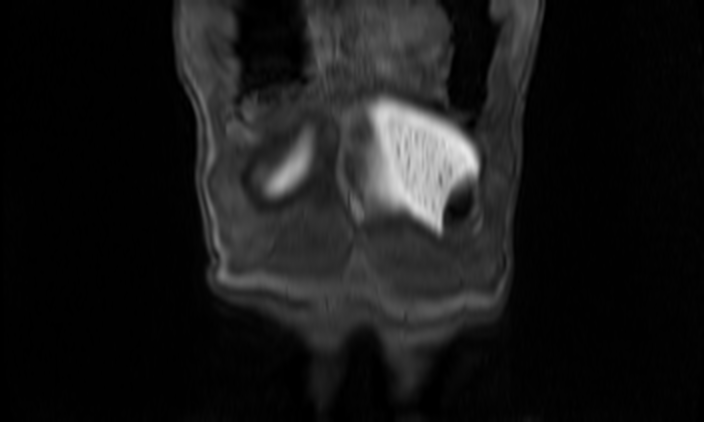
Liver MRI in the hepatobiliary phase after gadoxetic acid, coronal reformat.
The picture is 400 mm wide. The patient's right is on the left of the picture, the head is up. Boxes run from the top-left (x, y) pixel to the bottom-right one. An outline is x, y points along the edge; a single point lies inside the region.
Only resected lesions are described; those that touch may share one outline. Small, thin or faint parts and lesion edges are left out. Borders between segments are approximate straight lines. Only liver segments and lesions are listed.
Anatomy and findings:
- S2: outline 379,95 397,106 427,106 435,116 452,116 453,125 471,138 481,167 472,173 374,173 384,167 370,156 382,146 370,125 382,104
- S3: outline 367,174 471,174 473,183 467,178 464,189 451,191 441,235 429,236 420,230 414,215 391,210 386,199 366,199 380,193 362,188
- S4: (292, 175)
This slice passes through no resected lesion.